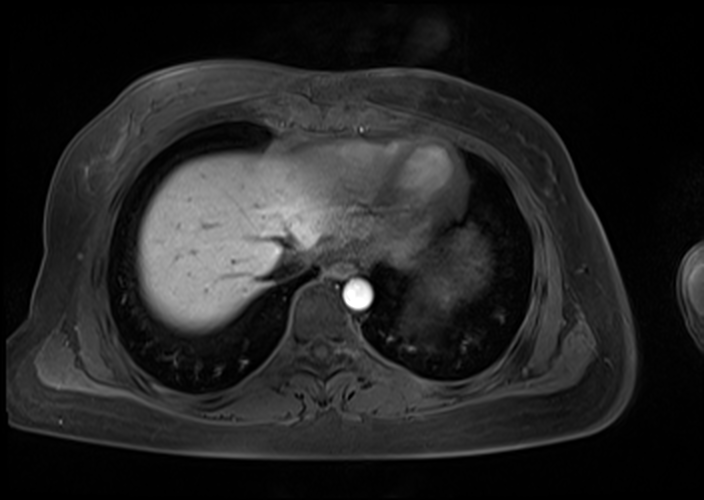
Gd-EOB-DTPA MRI, hepatobiliary phase, before liver resection, transverse slice.
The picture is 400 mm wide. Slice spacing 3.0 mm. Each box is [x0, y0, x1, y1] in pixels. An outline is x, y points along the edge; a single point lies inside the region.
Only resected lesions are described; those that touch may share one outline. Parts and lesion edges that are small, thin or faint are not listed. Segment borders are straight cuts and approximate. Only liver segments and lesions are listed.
Segment II (left lateral section, superior) is seen at outline 294,172 301,172 307,176 307,179 315,186 331,214 331,225 311,245 304,245 300,241 300,234 298,233 298,202 296,201. Segment IV (left medial section) lies at outline 216,158 265,158 291,166 295,178 299,239 295,235 272,239 202,163. Segment VII (right posterior section, superior) is seen at outline 262,280 267,281 253,297 242,301 227,317 209,325 182,325 168,319 158,309 158,306. Segment VIII (right anterior section, superior) occupies outline 198,162 265,230 279,253 267,279 156,305 148,295 142,271 144,222 160,190 178,172.